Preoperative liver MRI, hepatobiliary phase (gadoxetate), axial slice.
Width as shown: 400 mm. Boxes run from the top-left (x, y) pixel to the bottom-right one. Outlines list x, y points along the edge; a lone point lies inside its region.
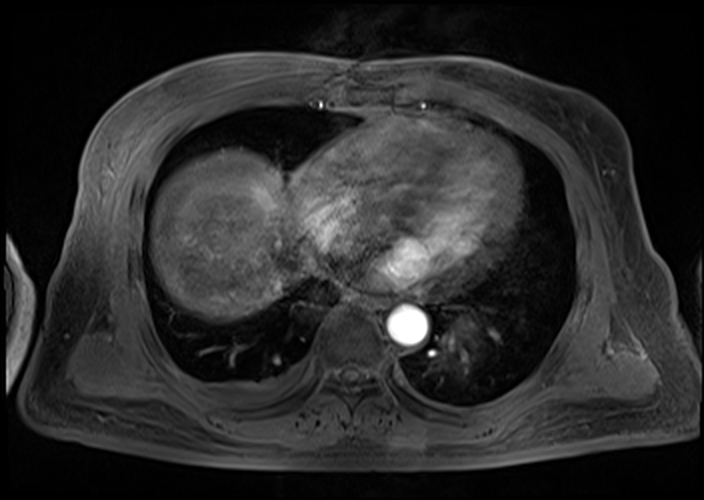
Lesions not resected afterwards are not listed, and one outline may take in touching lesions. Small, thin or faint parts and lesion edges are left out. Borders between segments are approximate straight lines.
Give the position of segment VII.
Outline 224,148 251,150 277,172 283,184 291,226 291,261 287,285 271,305 237,319 210,321 184,309 162,287 152,263 150,222 158,190 166,176 190,158.
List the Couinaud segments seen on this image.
Segment VII.
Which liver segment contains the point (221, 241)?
Segment VII.